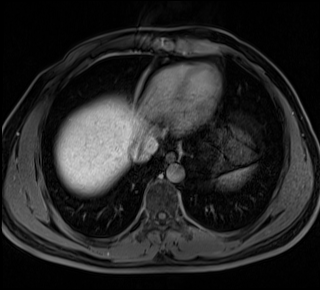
Preoperative liver MRI, hepatobiliary phase (gadoxetate): 8 axial slices through the liver, ordered from head to feet.
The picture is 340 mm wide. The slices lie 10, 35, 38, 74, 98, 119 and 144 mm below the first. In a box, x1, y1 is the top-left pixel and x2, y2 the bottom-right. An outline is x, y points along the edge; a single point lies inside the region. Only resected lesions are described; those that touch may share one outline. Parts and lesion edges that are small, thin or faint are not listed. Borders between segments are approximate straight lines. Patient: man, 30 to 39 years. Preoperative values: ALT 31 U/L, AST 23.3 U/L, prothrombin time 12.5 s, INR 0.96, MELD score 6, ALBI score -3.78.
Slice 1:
Seen here: segments IV, VII and VIII.
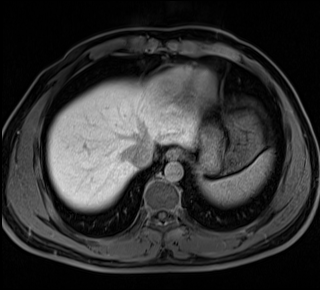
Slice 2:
Seen here: segments II, IV, VII and VIII.
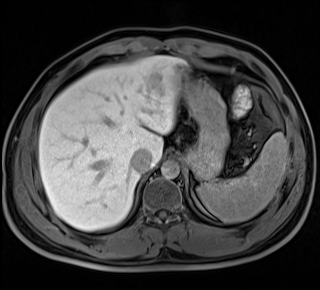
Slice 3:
Seen here: segments I, II, IV, VII and VIII. Liver lesion at x1=148 y1=71 x2=165 y2=96, located in segment II, longest diameter 29 mm here, darker than the surrounding parenchyma.
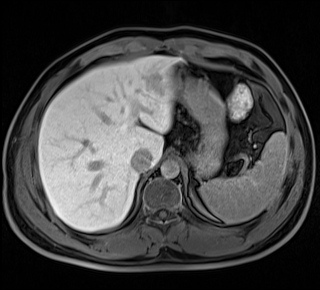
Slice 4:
Seen here: segments I, II, IV, VII and VIII. Liver lesion at x1=142 y1=71 x2=164 y2=97, located in segment II, longest diameter 32 mm here.
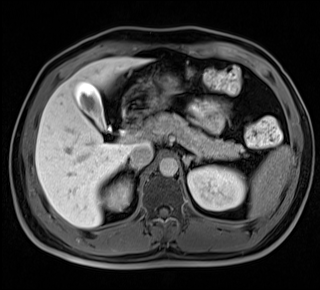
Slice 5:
Seen here: segments III, IV, V and VI.
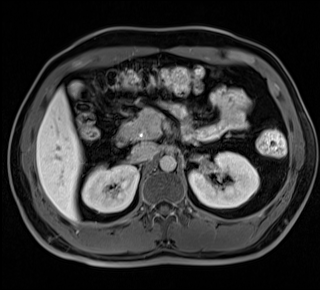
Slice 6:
Seen here: segments V and VI.
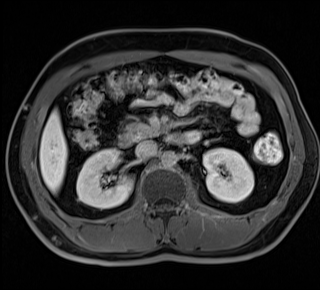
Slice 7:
Seen here: the liver.
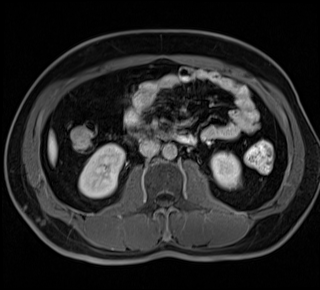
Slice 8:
Seen here: the liver.
Impression: liver lesion in segment II, up to 32 mm across; later resected. Pathology result on record: hepatocellular carcinoma.
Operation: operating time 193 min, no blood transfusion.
Outcome: no grade B/C post-hepatectomy liver failure.